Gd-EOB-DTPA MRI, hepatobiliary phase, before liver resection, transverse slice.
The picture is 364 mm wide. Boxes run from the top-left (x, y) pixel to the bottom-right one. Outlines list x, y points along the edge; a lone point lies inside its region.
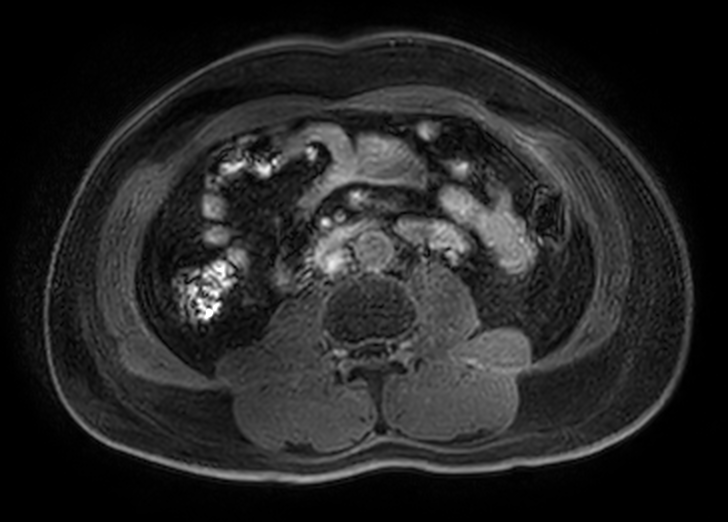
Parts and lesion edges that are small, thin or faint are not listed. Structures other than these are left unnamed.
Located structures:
- Right paraspinal muscle group (erector spinae): (234, 370) to (369, 451)
- Left paraspinal muscle group (erector spinae): (388, 358) to (517, 439)